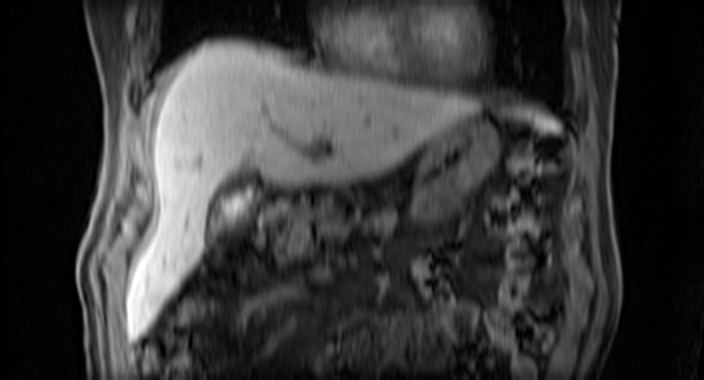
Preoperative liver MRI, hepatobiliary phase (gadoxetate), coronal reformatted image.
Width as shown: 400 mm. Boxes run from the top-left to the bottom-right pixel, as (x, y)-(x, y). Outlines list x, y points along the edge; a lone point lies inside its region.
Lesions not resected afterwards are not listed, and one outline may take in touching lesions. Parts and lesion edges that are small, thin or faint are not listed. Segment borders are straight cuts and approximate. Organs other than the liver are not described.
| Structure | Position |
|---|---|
| segment II | (409, 115) |
| segment III | (349, 160) |
| segment IV | (275, 110) |
| segment V | (186, 181) |
| segment VIII | (176, 132) |